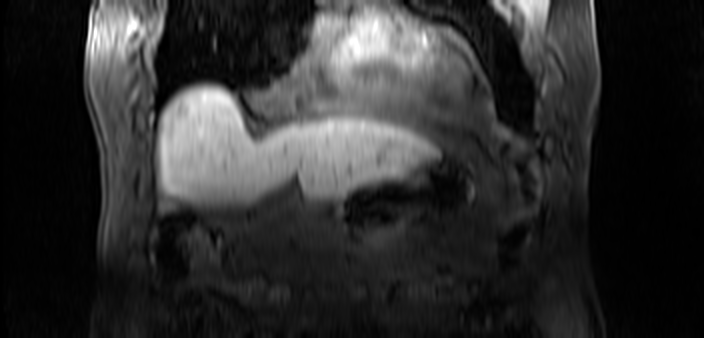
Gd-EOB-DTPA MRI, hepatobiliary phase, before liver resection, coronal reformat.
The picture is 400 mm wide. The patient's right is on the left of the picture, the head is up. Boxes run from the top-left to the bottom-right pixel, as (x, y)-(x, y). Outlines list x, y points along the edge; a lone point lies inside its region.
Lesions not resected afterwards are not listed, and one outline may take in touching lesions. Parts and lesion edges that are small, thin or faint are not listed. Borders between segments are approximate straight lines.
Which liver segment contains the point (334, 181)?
Segment 3.
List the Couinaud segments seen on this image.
Segments 2, 3 and 4.
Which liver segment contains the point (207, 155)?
Segment 4.